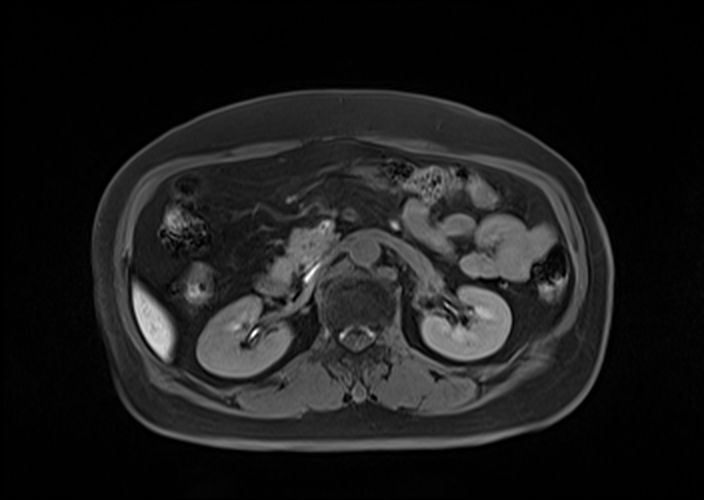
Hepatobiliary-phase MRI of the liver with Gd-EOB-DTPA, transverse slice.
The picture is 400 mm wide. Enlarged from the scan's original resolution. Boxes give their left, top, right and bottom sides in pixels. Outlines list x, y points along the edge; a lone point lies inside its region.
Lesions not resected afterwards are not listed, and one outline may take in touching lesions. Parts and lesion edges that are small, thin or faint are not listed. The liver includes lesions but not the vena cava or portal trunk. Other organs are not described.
Located structures:
- Liver: outline (134, 288) (139, 288) (161, 310) (169, 324) (171, 345) (165, 357) (150, 345) (140, 327) (134, 309)
- Right back muscle group (paraspinal): outline (304, 364) (325, 364) (349, 374) (349, 391) (341, 409) (306, 411) (299, 417) (280, 417) (273, 413) (256, 415) (238, 399) (246, 390) (285, 388) (288, 385) (286, 376)
- Left back muscle group (paraspinal): outline (392, 352) (425, 368) (434, 382) (439, 382) (442, 376) (450, 380) (471, 380) (473, 391) (469, 399) (457, 409) (441, 415) (422, 415) (415, 409) (392, 411) (384, 407) (366, 387) (366, 374) (378, 366) (389, 370)
No lesion that was later resected is cut by this slice.